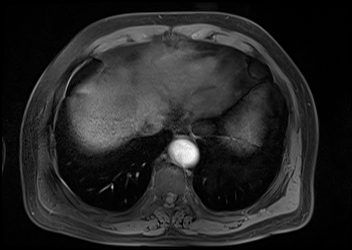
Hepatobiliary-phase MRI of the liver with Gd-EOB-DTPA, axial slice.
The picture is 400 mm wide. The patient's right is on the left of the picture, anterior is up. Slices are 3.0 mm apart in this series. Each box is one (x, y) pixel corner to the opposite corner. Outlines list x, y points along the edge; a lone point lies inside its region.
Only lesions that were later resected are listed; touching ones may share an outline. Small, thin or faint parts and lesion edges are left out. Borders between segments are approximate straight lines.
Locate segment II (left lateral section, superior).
Outline 136,61 144,64 157,80 165,87 168,93 166,98 168,110 162,113 162,119 160,122 157,120.
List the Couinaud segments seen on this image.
Segments II, IV and VIII.
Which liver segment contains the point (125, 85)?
Segment IV (left medial section).
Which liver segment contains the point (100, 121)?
Segment VIII (right anterior section, superior).
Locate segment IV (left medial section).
Outline 134,61 136,62 158,123 148,119 140,122 90,78 102,73 107,68 114,65 118,65 123,68.
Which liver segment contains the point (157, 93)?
Segment II (left lateral section, superior).